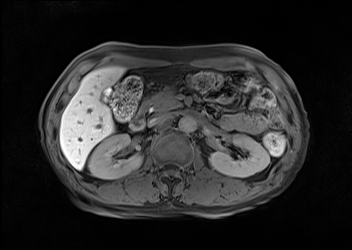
Hepatobiliary-phase MRI of the liver with Gd-EOB-DTPA, axial slice.
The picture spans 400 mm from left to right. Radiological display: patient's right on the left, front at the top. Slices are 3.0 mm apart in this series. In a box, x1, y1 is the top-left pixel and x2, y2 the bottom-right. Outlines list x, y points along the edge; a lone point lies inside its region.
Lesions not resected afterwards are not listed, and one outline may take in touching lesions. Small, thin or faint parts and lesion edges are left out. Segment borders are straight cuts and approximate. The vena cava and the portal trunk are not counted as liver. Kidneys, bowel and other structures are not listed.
On this slice:
- Liver: outline 113,66 127,67 111,85 107,85 102,89 99,96 99,101 111,112 114,130 111,134 98,141 90,149 84,160 82,169 76,169 69,162 61,149 61,118 72,98 76,94 83,78 89,73
- Right paraspinal muscle group (erector spinae): x1=98 y1=178 x2=165 y2=204
- Left paraspinal muscle group (erector spinae): x1=174 y1=178 x2=250 y2=204